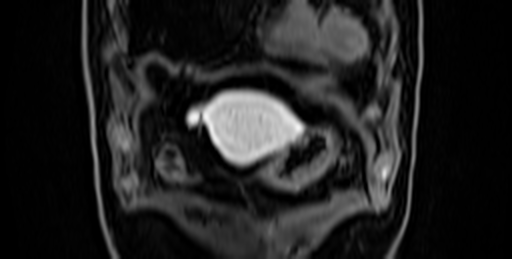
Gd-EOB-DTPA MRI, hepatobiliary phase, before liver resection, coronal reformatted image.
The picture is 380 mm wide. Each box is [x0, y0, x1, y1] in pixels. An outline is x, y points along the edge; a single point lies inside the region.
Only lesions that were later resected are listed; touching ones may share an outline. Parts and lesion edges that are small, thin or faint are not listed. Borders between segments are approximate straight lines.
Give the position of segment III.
Outline 221,93 264,93 267,97 274,97 301,122 301,128 286,145 282,145 280,149 272,149 270,153 264,153 254,161 247,161 244,165 227,161 214,144 202,116 202,110.
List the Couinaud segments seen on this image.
Segment III.
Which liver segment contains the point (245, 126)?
Segment III.